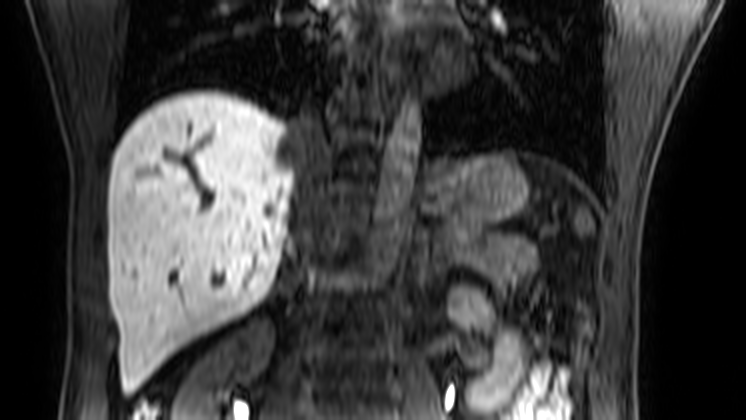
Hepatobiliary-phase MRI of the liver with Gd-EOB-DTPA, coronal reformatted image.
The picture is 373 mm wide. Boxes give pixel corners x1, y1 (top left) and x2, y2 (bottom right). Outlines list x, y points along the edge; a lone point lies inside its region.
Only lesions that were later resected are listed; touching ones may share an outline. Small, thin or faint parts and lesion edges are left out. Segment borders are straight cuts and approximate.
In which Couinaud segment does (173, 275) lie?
Segment V.
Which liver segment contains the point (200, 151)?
Segment VIII.
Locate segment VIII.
Outline 195,88 238,92 249,100 258,100 263,108 289,125 281,149 283,158 297,169 289,211 110,211 118,149 128,121 134,120 141,108 171,92 192,92.
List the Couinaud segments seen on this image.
Segments V and VIII.